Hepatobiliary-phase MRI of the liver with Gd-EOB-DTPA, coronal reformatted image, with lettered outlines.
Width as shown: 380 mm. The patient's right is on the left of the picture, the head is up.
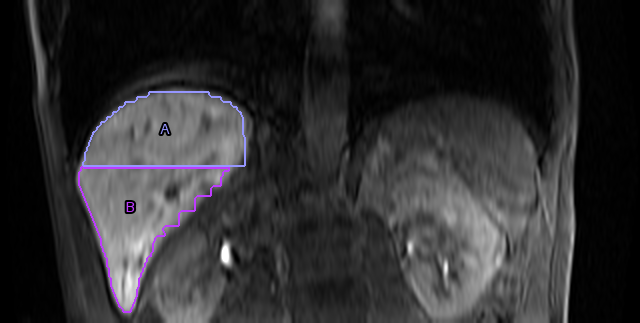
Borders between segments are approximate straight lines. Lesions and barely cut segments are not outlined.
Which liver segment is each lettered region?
A: segment 7
B: segment 6